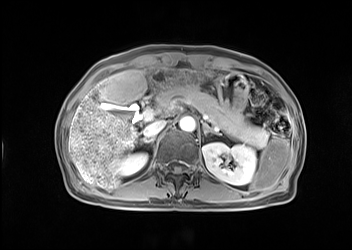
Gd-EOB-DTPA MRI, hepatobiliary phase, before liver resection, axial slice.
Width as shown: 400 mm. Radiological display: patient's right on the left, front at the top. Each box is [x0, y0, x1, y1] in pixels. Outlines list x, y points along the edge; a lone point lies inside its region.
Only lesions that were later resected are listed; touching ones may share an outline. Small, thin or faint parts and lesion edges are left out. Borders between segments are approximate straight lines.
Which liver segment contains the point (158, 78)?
S3.
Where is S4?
[85, 68, 147, 105].
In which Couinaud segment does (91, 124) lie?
S5.
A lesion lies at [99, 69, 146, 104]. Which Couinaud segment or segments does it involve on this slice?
S4.
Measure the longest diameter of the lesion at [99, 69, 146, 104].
About 59 mm.
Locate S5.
[69, 97, 131, 143].
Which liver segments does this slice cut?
S3, S4, S5 and S6.
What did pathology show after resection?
Hepatocellular carcinoma.